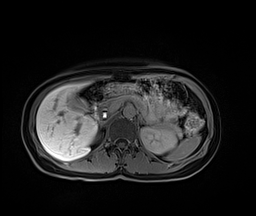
Preoperative liver MRI, hepatobiliary phase (gadoxetate), transverse slice.
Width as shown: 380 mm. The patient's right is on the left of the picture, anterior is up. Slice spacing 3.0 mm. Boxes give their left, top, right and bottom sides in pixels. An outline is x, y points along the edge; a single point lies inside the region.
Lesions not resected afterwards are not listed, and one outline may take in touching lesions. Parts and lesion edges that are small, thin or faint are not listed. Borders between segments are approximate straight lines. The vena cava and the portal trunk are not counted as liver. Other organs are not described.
The liver is seen at left=37, top=84, right=97, bottom=160. The spleen occupies outline (198, 136) (200, 137) (200, 142) (195, 149) (188, 155) (178, 160) (166, 160) (163, 158) (164, 156) (173, 153) (177, 147) (186, 139) (190, 139). The right paraspinal musculature is seen at left=71, top=150, right=116, bottom=173. The left paraspinal musculature is seen at left=124, top=153, right=167, bottom=173.